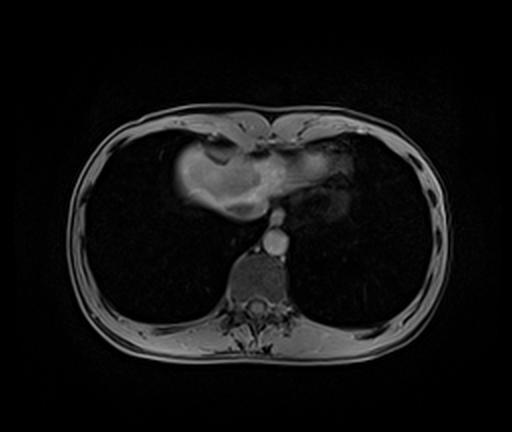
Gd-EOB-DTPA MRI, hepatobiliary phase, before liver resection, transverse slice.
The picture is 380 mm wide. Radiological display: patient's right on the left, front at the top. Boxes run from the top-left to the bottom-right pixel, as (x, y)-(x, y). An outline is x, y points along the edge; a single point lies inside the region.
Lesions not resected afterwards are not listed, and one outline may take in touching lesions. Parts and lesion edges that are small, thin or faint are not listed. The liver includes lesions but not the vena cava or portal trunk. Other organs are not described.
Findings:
- Liver: outline (192, 148) (199, 148) (218, 166) (225, 166) (236, 156) (243, 156) (252, 164) (281, 160) (287, 172) (287, 183) (279, 191) (264, 191) (253, 199) (228, 197) (221, 205) (206, 203) (190, 195) (182, 185) (182, 158)